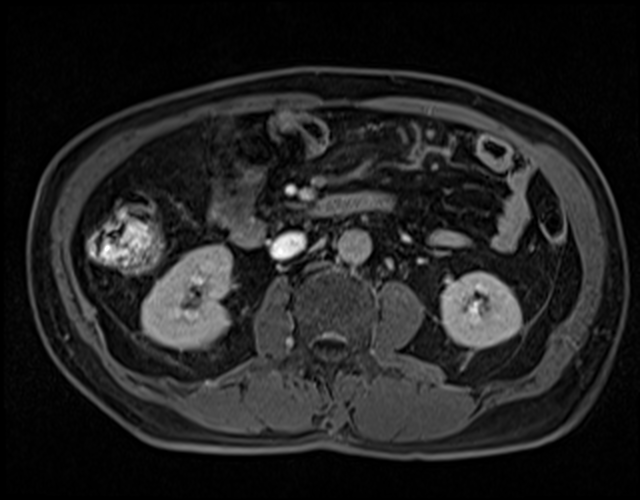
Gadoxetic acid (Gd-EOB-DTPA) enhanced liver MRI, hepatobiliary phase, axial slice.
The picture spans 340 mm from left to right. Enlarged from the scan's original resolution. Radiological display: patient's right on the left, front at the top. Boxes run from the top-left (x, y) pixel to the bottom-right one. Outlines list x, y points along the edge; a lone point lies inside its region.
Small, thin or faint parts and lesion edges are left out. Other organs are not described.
{"right paraspinal muscle group": "outline 264,374 299,378 319,388 321,413 311,418 307,431 272,433 264,429 259,433 236,433 196,417 184,405 190,392 230,384 243,390 250,378", "left paraspinal muscle group": "outline 346,376 372,382 378,378 395,378 432,386 455,386 467,392 471,411 465,421 439,435 403,439 370,437 360,431 354,408 338,397 338,384"}